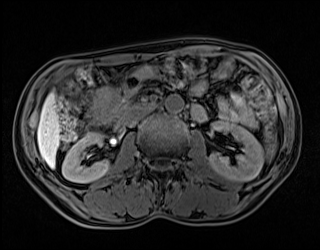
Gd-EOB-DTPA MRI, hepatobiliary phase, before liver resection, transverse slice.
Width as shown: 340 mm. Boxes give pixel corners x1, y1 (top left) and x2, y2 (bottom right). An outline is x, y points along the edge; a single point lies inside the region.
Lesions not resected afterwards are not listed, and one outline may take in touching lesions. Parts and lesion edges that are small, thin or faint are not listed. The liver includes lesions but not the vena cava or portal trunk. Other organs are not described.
{"liver": "outline 52,87 54,88 55,93 58,123 58,144 55,152 53,169 41,154 38,141 38,130 42,110", "right paraspinal muscle group": "outline 133,181 140,184 141,188 149,181 150,189 154,193 151,206 141,216 132,216 128,212 124,215 106,216 87,209 83,204 85,195 91,191 101,189 107,192 124,183 128,186", "left paraspinal muscle group": "outline 177,181 183,191 186,190 185,182 209,186 221,192 232,191 238,196 237,204 213,215 197,208 192,209 189,214 175,213 171,208 167,207 166,195 169,190 174,191"}
No resected lesion lies on this slice.